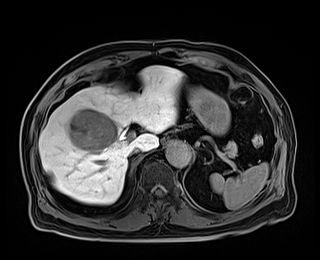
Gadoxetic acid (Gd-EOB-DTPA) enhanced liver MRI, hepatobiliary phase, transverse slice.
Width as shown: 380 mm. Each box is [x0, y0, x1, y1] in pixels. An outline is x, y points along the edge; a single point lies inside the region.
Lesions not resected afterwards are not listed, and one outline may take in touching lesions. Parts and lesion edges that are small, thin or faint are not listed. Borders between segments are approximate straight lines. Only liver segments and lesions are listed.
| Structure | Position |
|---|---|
| segment I | (146, 142) |
| segment III | (157, 105) |
| segment IV | (118, 105) |
| segment VII | (98, 182) |
| segment VIII | (76, 130) |
| focal liver lesion | [68, 109, 118, 153]; located in segment VIII; longest diameter 62 mm here; darker than the surrounding parenchyma |